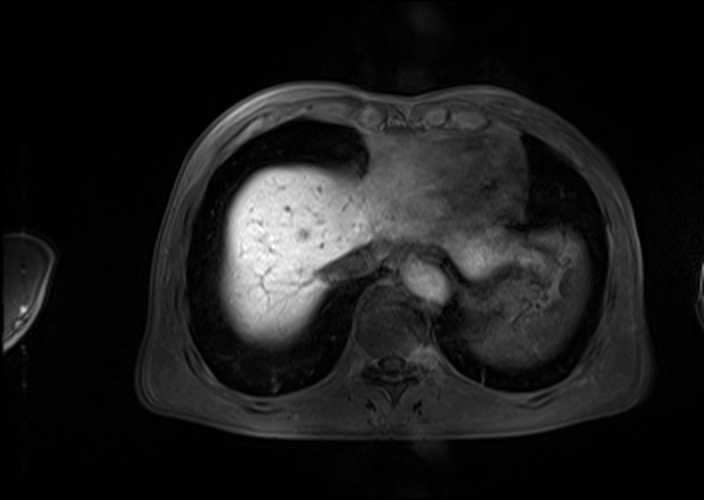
Liver MRI in the hepatobiliary phase after gadoxetic acid, axial slice.
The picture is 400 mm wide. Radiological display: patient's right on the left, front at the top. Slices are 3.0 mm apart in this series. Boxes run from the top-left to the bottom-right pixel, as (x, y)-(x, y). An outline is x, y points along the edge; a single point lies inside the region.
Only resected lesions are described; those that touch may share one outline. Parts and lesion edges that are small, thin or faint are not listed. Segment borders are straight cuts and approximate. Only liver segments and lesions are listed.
Findings:
- Segment II (left lateral section, superior): outline (406, 206) (407, 217) (415, 226) (415, 231) (410, 231) (409, 233) (394, 233) (393, 231) (390, 231) (388, 226) (398, 217) (398, 214) and outline (454, 234) (463, 234) (464, 236) (493, 234) (502, 244) (507, 246) (507, 249) (511, 252) (511, 259) (495, 267) (490, 267) (483, 273) (470, 275) (458, 265) (452, 252) (448, 249) (446, 242)
- Segment IV (left medial section): outline (276, 168) (313, 168) (348, 182) (383, 178) (390, 188) (403, 176) (409, 182) (411, 197) (383, 231) (356, 245) (282, 181) (272, 171)
- Segment VII (right posterior section, superior): outline (314, 280) (321, 280) (323, 289) (305, 321) (287, 337) (258, 339) (246, 335) (236, 325) (230, 311) (232, 306)
- Segment VIII (right anterior section, superior): outline (266, 170) (271, 170) (355, 245) (326, 263) (317, 274) (319, 279) (230, 307) (226, 289) (230, 214) (242, 190)
- Hepatic lesion: outline (300, 218) (307, 218) (309, 220) (309, 227) (307, 229) (302, 229) (301, 227) (298, 227) (298, 220); in segment VIII; longest diameter 7 mm here